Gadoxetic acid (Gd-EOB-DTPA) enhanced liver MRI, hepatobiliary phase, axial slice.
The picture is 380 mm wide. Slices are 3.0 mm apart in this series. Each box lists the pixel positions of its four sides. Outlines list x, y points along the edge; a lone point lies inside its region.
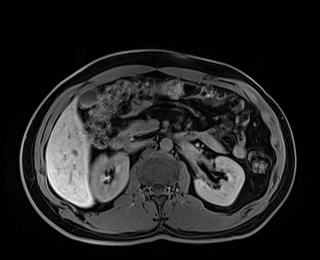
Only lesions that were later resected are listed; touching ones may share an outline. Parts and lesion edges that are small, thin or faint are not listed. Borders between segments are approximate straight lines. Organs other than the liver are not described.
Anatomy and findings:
- Segment V: outline (74, 100) (76, 101) (76, 114) (88, 144) (87, 157) (46, 162) (46, 150) (52, 131) (63, 111)
- Segment VI: outline (85, 158) (87, 158) (87, 185) (92, 198) (92, 203) (88, 206) (81, 206) (66, 199) (54, 189) (48, 177) (47, 163)
No resected lesion lies on this slice.